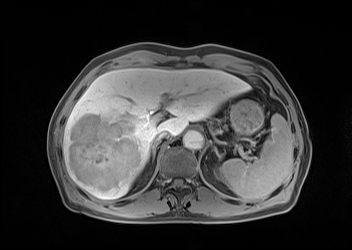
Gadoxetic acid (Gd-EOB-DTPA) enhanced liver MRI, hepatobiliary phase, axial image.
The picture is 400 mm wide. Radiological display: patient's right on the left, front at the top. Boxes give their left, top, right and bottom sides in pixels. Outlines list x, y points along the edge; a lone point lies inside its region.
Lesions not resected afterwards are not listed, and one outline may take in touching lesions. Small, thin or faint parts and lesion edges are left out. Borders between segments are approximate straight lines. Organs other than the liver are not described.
Segment I (caudate lobe) is seen at outline (172, 117) (179, 117) (186, 120) (186, 126) (178, 134) (175, 135) (168, 131) (157, 132) (157, 127) (162, 122). Segment III (left lateral section, inferior): outline (191, 69) (221, 71) (238, 78) (251, 88) (228, 97) (208, 115) (197, 120) (188, 121) (182, 117) (175, 116) (166, 109) (166, 107) (170, 106) (174, 100) (172, 95) (169, 93) (169, 71). Segment IV (left medial section) lies at outline (135, 68) (168, 71) (168, 93) (164, 93) (157, 107) (152, 110) (148, 110) (147, 113) (101, 77) (104, 74) (112, 71). Segment VII (right posterior section, superior) occupies outline (149, 142) (150, 142) (144, 163) (132, 178) (126, 191) (117, 197) (102, 198) (96, 196) (81, 186) (70, 174) (67, 164) (69, 163). Segment VIII (right anterior section, superior) lies at outline (100, 77) (143, 110) (147, 114) (148, 120) (156, 128) (156, 133) (148, 142) (67, 163) (65, 143) (66, 127) (69, 118) (82, 96) (93, 82). The liver lesion occupies outline (86, 114) (119, 120) (133, 127) (127, 136) (136, 143) (141, 160) (116, 188) (103, 191) (85, 185) (70, 170) (70, 132), lying in segments VII and VIII, 92 mm across on this slice.